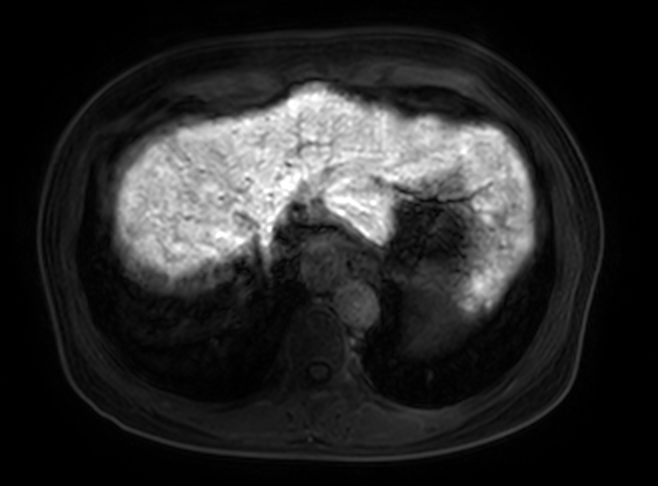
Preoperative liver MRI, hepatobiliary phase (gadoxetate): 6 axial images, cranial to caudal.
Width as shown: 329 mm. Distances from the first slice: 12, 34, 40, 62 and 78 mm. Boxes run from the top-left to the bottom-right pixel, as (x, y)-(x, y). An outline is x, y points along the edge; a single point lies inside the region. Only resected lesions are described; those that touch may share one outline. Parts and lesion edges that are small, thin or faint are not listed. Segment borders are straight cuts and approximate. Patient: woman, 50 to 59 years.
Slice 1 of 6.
Cuts Couinaud segments II, IV, VII and VIII.
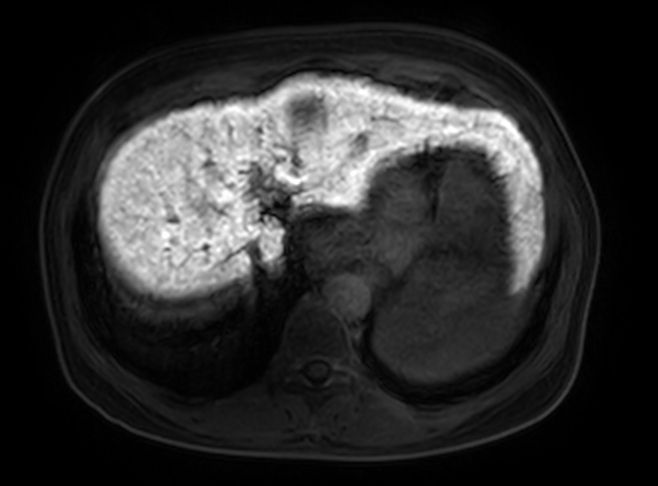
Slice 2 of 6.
Cuts Couinaud segments I, II, IV, VII and VIII. Lesion at (292, 94)-(323, 125), lying in Couinaud segment II, longest diameter 17 mm here, hypointense relative to the liver.
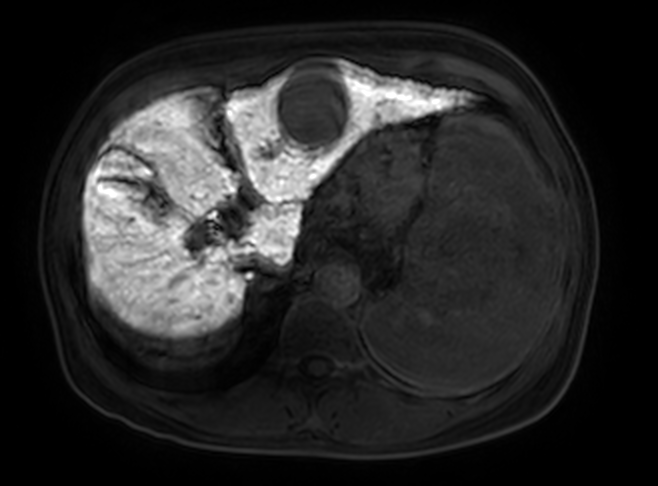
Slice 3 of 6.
Cuts Couinaud segments I, III, IV, V and VI. Lesion at (278, 60)-(347, 149), lying in Couinaud segment III, 46 mm across on this slice, hypointense relative to the liver.
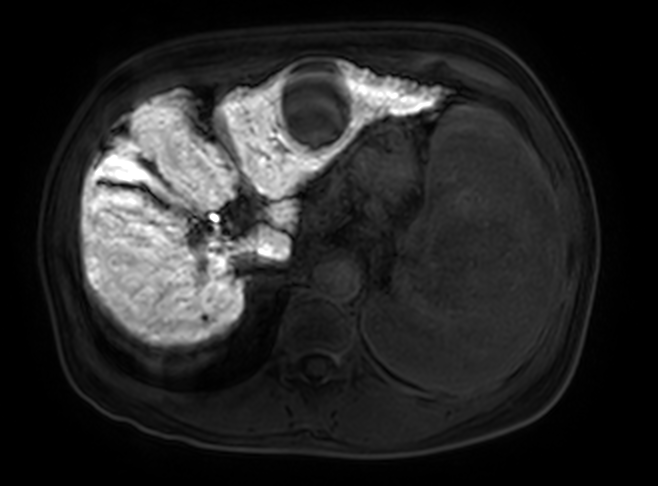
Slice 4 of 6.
Cuts Couinaud segments I, III, IV, V and VI. Lesion at (282, 58)-(347, 147), located in Couinaud segment III, longest diameter 46 mm here, darker than the surrounding parenchyma.
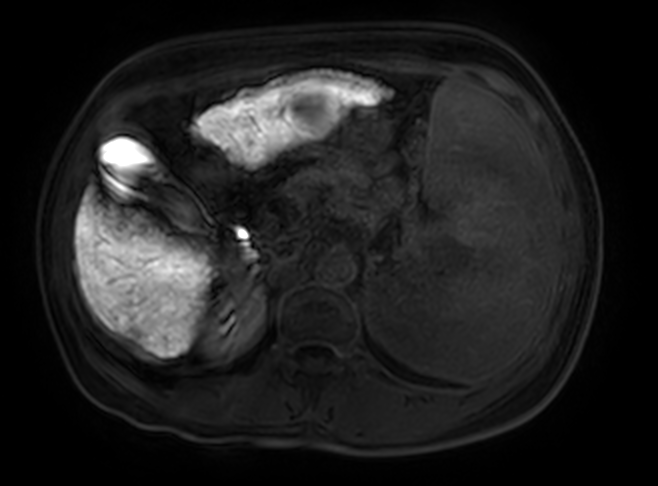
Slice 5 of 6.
Cuts Couinaud segments III, V and VI. Lesion at (294, 96)-(325, 127), located in Couinaud segment III, 16 mm across on this slice, darker than the surrounding parenchyma.
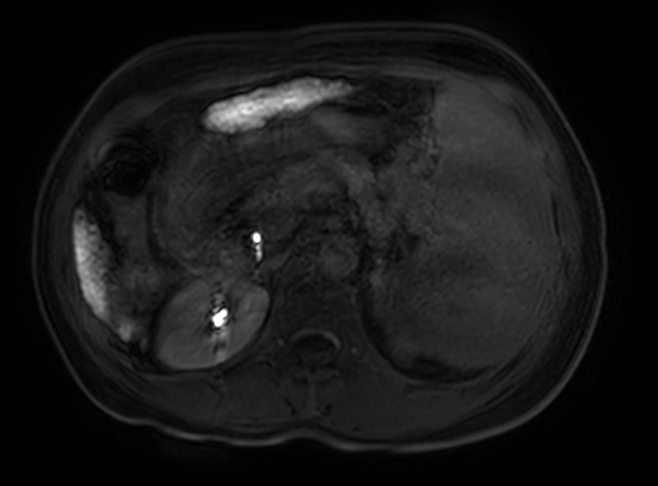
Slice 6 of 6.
Cuts the liver.
Summary: lesion in Couinaud segment III, extending into Couinaud segment II, up to 46 mm across; later resected. Histology of the resected specimen: hepatocellular carcinoma. Pathology of the surrounding liver: fibrosis or cirrhosis.